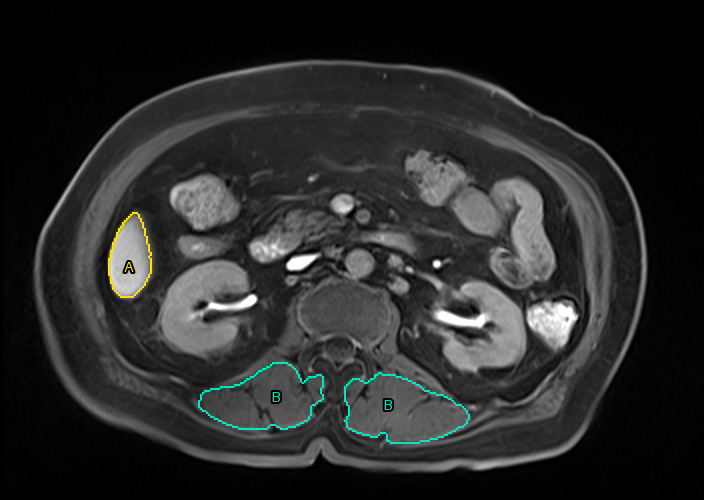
Preoperative liver MRI, hepatobiliary phase (gadoxetate), axial image, with lettered outlines.
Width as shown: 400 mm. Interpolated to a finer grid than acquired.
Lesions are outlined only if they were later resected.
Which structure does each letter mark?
A: liver
B: paraspinal muscle group